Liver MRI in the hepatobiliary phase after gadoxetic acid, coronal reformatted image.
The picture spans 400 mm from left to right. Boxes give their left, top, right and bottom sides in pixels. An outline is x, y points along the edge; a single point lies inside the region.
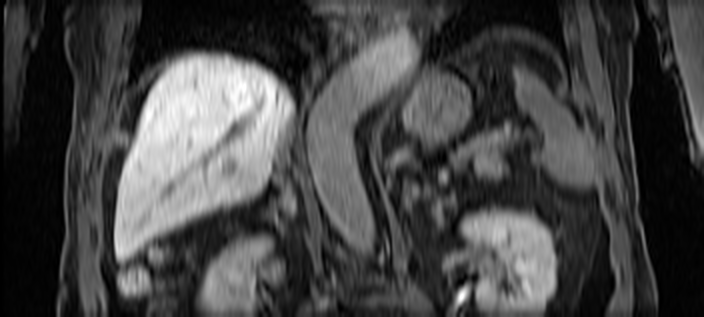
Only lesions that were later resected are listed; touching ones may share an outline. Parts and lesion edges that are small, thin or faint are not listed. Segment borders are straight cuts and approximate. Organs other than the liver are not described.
Segment 5 lies at (162, 184). Segment 6: (262, 153). Segment 7 lies at (257, 101). Segment 8 is seen at (185, 106).